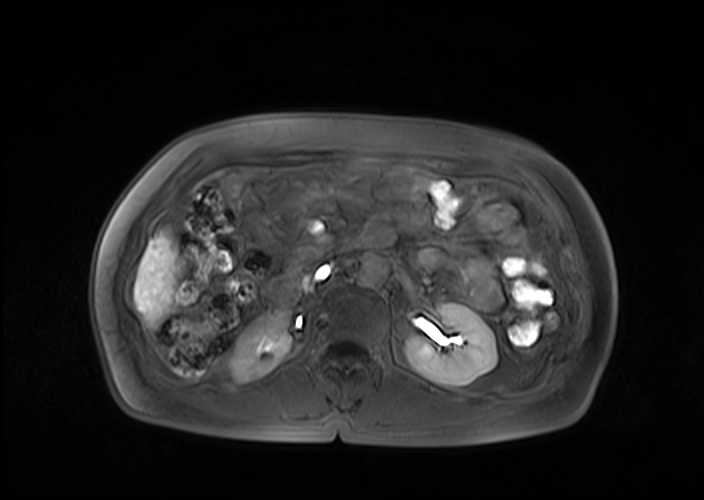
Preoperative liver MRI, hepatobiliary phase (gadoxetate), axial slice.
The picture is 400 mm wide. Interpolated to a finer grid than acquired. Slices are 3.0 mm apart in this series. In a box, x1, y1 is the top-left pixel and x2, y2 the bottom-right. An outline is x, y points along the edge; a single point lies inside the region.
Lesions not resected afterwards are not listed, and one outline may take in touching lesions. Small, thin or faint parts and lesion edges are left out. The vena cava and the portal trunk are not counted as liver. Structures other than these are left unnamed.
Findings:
- Liver: x1=136 y1=234 x2=179 y2=319
- Right back muscle group (paraspinal): (299, 395)
- Left back muscle group (paraspinal): (396, 401)